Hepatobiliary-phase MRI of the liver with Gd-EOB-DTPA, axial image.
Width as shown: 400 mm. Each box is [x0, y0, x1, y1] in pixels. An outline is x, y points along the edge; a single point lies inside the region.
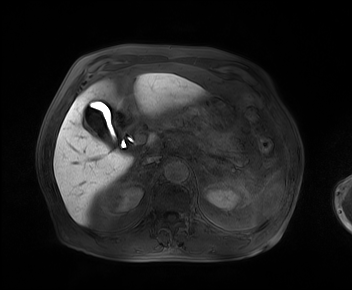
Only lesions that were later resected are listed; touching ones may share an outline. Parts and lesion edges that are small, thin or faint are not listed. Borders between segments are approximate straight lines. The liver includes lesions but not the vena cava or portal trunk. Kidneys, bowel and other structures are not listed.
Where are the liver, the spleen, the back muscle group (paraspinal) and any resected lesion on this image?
The liver is seen at outline 106,79 115,81 114,92 109,97 93,98 89,101 82,110 82,125 113,150 123,150 133,155 134,158 121,177 94,197 86,224 83,225 72,217 63,200 55,177 53,159 62,124 72,104 91,85 and outline 143,73 175,73 199,85 207,93 188,104 155,117 147,116 140,111 133,90 136,78. Spleen: outline 272,179 280,180 280,183 282,184 282,194 280,195 278,206 270,214 264,215 260,211 260,199 262,198 264,188. The back muscle group (paraspinal) lies at outline 141,230 147,230 150,239 154,239 162,247 162,249 155,252 148,252 144,250 138,250 134,252 119,252 108,249 99,242 100,241 103,242 110,239 121,239 127,236 134,235 and point (163, 237) and point (203, 240).